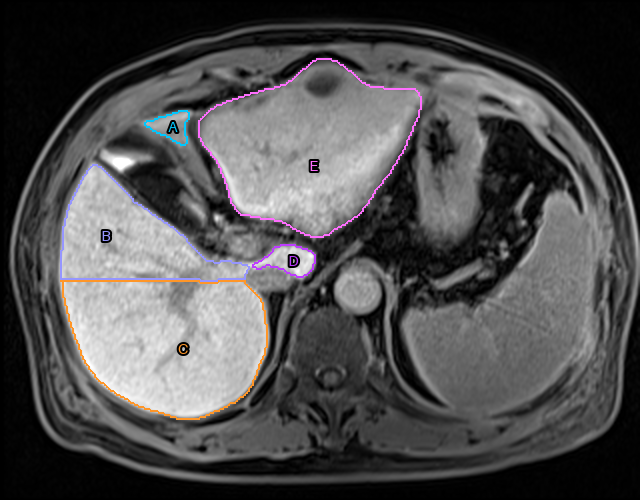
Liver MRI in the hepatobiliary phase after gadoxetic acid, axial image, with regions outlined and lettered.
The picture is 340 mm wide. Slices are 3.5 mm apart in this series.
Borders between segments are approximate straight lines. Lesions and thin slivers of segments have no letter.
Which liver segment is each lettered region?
A: S4
B: S5
C: S6
D: S1
E: S3